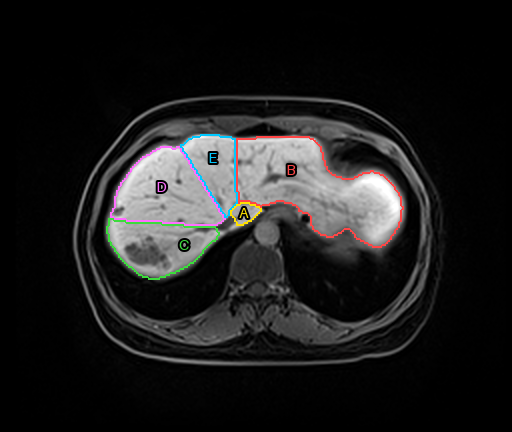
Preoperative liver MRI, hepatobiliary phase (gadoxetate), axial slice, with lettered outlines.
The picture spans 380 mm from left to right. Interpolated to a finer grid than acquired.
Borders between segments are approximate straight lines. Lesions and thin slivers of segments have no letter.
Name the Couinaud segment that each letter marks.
A: segment I
B: segment II
C: segment VII
D: segment VIII
E: segment IV